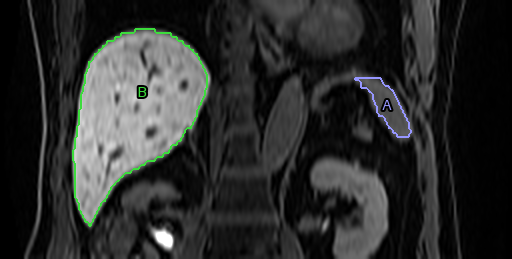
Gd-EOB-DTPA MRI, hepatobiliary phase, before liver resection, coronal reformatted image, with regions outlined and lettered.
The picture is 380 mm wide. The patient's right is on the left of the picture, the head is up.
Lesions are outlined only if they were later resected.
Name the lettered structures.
A: spleen
B: liver